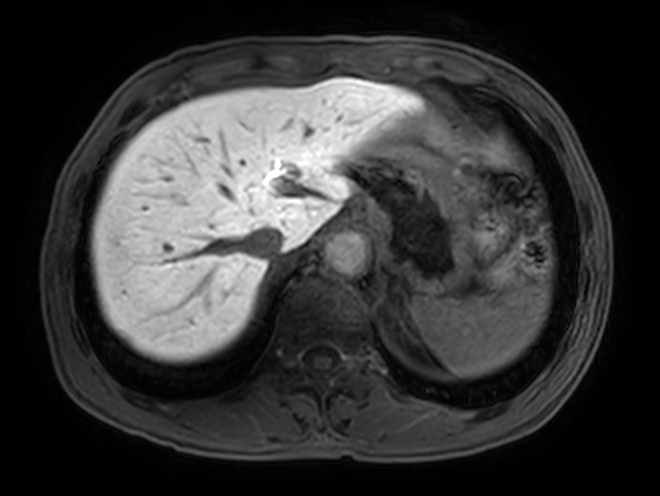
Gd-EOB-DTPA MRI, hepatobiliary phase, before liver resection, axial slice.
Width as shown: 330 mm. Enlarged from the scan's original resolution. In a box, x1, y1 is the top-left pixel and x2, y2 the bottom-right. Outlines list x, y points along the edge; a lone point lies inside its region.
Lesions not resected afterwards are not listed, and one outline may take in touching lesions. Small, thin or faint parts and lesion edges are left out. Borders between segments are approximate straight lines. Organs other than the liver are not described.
On this slice:
- Segment I: (296, 217)
- Segment II: (308, 131)
- Segment IV: (213, 135)
- Segment VII: (182, 306)
- Segment VIII: (153, 204)
No lesion that was later resected is cut by this slice.